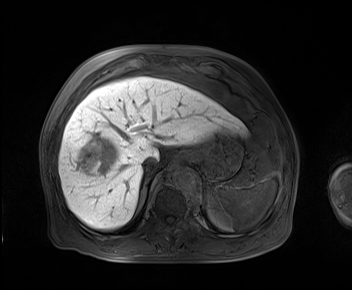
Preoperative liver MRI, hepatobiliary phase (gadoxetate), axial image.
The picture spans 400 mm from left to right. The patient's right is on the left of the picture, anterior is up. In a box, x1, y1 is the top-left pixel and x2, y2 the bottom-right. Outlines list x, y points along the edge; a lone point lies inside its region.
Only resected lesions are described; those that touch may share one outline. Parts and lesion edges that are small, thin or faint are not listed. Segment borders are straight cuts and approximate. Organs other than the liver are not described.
Segment I (caudate lobe) lies at (151, 151). Segment II (left lateral section, superior): (177, 115). Segment IV (left medial section) lies at (121, 101). Segment VII (right posterior section, superior) lies at (105, 201). Segment VIII (right anterior section, superior) is seen at (91, 144). The lesion occupies x1=79 y1=132 x2=116 y2=174, located in segment VIII, longest diameter 49 mm here, darker than the surrounding parenchyma.